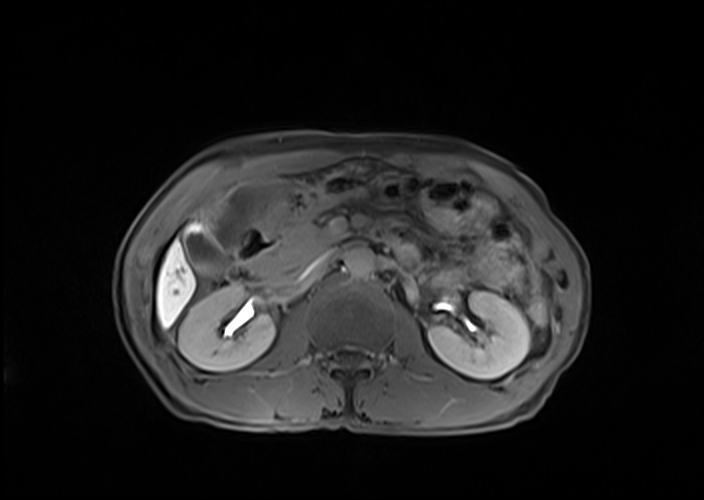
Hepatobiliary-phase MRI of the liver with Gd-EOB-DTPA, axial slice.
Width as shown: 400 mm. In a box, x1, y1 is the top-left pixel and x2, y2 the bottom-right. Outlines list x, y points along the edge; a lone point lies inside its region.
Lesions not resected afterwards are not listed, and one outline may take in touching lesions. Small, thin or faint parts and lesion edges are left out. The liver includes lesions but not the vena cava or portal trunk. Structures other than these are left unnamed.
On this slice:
- Liver: outline 174,240 181,246 185,261 195,276 195,291 171,327 164,329 158,319 156,288 164,256 and point (229, 218)
- Right paraspinal musculature: outline 298,370 311,370 335,382 341,388 339,409 322,409 315,419 290,419 275,413 260,417 220,409 204,401 198,391 208,380 228,376 271,378
- Left paraspinal musculature: outline 388,372 397,372 410,380 428,384 487,388 499,392 503,401 489,413 457,421 372,419 358,411 356,392 358,388 375,382